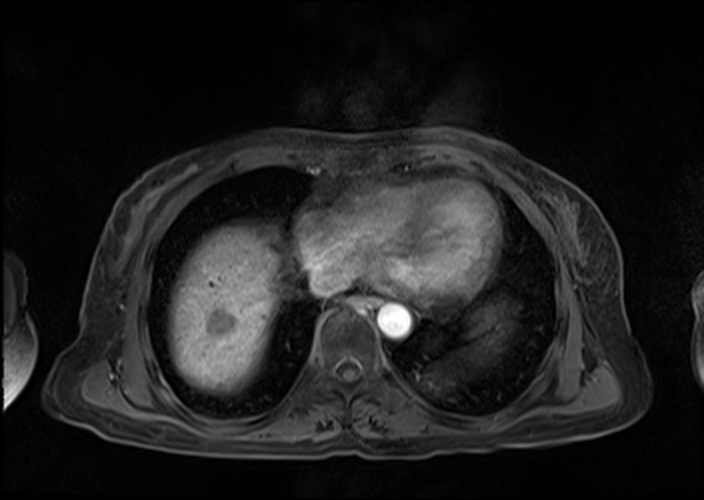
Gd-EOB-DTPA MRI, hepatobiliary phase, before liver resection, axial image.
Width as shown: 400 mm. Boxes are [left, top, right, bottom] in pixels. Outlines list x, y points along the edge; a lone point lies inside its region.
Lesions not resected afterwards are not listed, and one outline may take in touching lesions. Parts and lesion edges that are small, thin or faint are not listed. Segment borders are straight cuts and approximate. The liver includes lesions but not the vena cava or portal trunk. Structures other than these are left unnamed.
{"liver": "outline 228,230 241,232 273,250 277,260 279,297 263,332 259,357 249,373 229,385 202,385 184,371 176,355 174,302 192,260 216,236", "liver lesion": "outline 218,308 229,312 235,318 235,323 225,331 210,333 206,329 206,324 208,323 208,314 214,310 217,310; in segment 7; measuring 18 mm on this slice; darker than the surrounding parenchyma"}